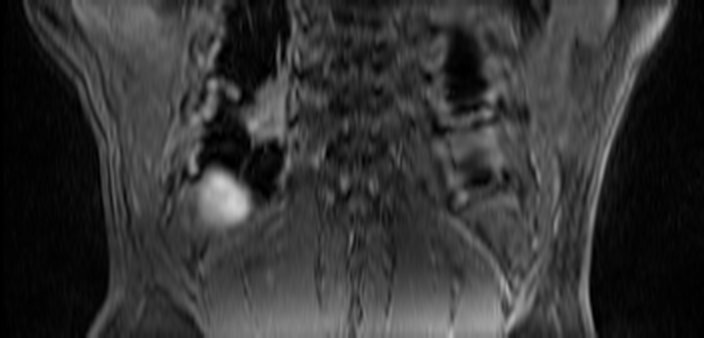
Gadoxetic acid (Gd-EOB-DTPA) enhanced liver MRI, hepatobiliary phase, coronal reformat.
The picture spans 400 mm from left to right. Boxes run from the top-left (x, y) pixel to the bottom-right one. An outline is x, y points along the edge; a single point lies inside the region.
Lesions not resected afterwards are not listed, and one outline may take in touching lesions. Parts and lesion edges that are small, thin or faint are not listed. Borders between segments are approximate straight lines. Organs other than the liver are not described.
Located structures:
- Segment 6: (196, 180) to (251, 226)
This slice passes through no resected lesion.